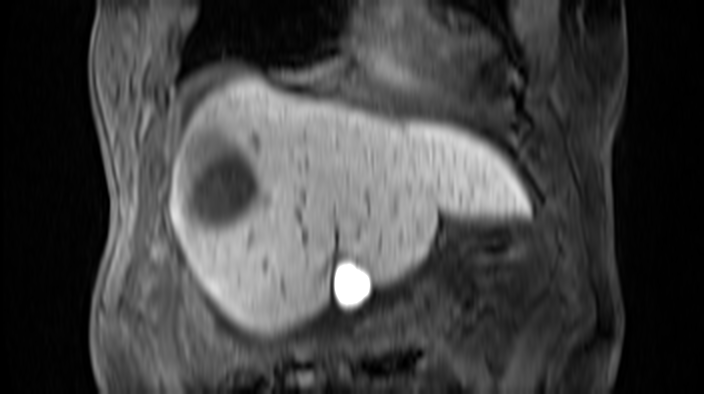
Preoperative liver MRI, hepatobiliary phase (gadoxetate), coronal reconstruction from the axial series.
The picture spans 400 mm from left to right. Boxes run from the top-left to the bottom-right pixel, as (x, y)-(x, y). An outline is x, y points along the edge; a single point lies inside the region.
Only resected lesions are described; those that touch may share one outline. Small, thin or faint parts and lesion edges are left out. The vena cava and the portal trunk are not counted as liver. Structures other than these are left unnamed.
The liver is seen at (168, 80)-(533, 338). The liver lesion is seen at (180, 135)-(261, 239), longest diameter 60 mm here, hypointense relative to the liver.